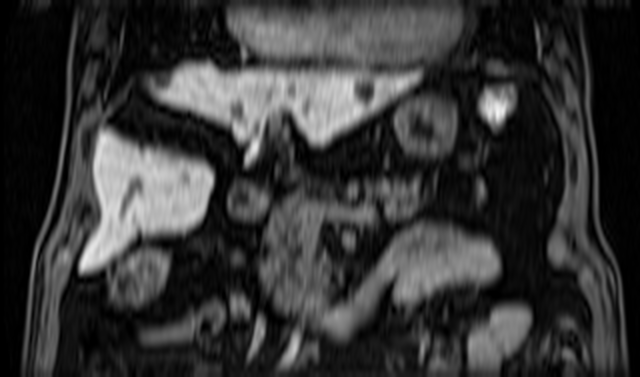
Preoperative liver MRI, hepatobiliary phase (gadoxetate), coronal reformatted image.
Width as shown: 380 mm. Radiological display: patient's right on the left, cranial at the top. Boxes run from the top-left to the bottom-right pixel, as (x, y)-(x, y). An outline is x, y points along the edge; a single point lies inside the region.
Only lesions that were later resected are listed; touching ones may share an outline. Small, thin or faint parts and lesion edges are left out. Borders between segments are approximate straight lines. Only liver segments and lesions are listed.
{"segment II": "outline (305, 65) (366, 65) (369, 71) (420, 71) (421, 80) (416, 87) (409, 87) (406, 93) (399, 93) (396, 99) (389, 99) (376, 117) (363, 117) (361, 123) (293, 123) (290, 107) (294, 78) (300, 75)", "segment III": "outline (298, 124) (361, 124) (361, 128) (355, 129) (353, 134) (341, 134) (330, 146) (309, 146) (300, 134)", "segment IV": "outline (153, 147) (168, 147) (171, 153) (188, 153) (191, 159) (205, 160) (213, 172) (213, 187) (200, 217) (196, 211) (183, 211) (170, 193) (153, 193) (148, 187) (148, 178) (140, 175) (140, 166) (133, 164) (132, 160) (148, 159) and outline (200, 65) (214, 65) (217, 71) (299, 71) (293, 78) (289, 111) (269, 117) (257, 134) (249, 134) (245, 145) (239, 146) (226, 117) (193, 117) (180, 105) (164, 104) (175, 88) (192, 86) (182, 78) (200, 77)", "segment V": "outline (94, 153) (148, 153) (148, 158) (131, 160) (147, 178) (147, 187) (153, 194) (170, 194) (183, 212) (196, 212) (199, 218) (203, 212) (201, 222) (178, 235) (130, 241) (118, 258) (81, 276) (82, 254) (102, 222)", "segment VIII": "outline (101, 130) (110, 130) (112, 135) (122, 135) (125, 141) (134, 141) (137, 147) (150, 147) (151, 151) (150, 153) (94, 152) (94, 142) (98, 139) and outline (177, 65) (199, 65) (201, 75) (183, 76) (181, 80) (183, 82) (190, 82) (190, 87) (175, 87) (173, 92) (167, 95) (166, 99) (157, 99) (156, 89) (164, 88) (166, 86) (166, 83) (170, 80) (172, 72) (176, 69)"}